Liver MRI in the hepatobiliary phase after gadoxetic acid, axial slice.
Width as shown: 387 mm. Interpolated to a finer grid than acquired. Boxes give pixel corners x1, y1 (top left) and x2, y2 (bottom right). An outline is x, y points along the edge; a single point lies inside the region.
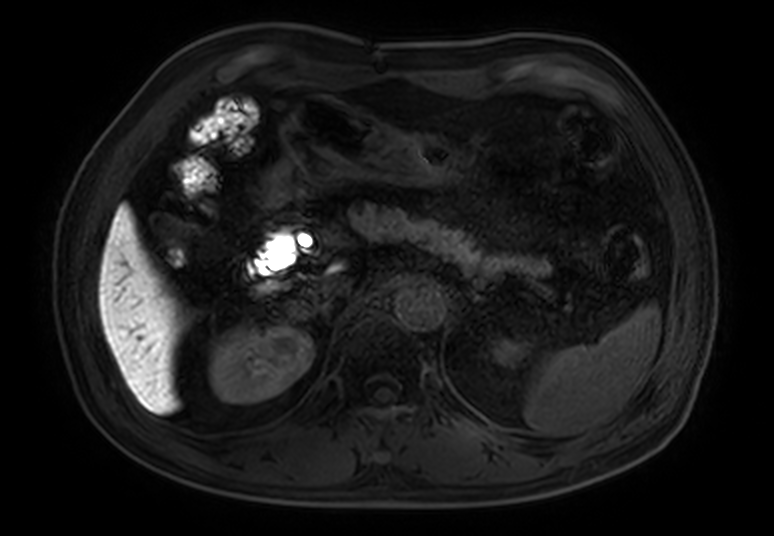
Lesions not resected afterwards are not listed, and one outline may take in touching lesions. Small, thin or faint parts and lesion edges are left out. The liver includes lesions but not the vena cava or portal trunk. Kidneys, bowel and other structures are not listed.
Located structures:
- Liver: x1=100 y1=204 x2=179 y2=413
- Spleen: outline 652,302 659,308 655,347 623,405 611,417 571,435 534,429 524,406 530,382 542,364 570,348 595,346
No resected lesion lies on this slice.